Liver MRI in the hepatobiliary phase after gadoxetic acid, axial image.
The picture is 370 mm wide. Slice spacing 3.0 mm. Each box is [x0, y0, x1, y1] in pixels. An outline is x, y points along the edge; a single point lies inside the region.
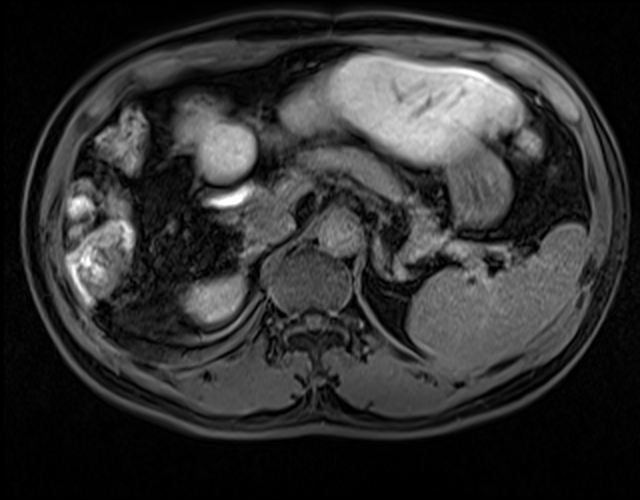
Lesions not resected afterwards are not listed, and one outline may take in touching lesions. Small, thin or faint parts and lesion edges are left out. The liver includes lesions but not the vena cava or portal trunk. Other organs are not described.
The liver lies at [184, 112, 253, 181] and [284, 56, 515, 159]. Spleen: outline 562,226 583,230 581,265 571,293 537,331 509,351 475,363 450,361 414,337 414,306 424,288 444,272 467,272 476,278 501,276 523,266 540,251 546,236.